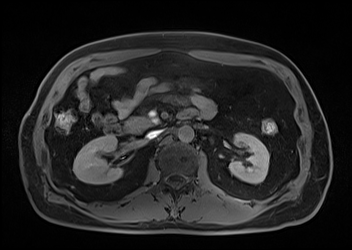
Hepatobiliary-phase MRI of the liver with Gd-EOB-DTPA, transverse slice.
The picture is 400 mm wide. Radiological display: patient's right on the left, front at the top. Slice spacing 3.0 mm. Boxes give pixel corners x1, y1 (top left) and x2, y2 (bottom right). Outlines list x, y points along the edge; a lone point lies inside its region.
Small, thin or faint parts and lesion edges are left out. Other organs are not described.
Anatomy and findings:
- Right paraspinal muscle group (erector spinae): x1=96 y1=194 x2=171 y2=221
- Left paraspinal muscle group (erector spinae): x1=178 y1=194 x2=253 y2=222